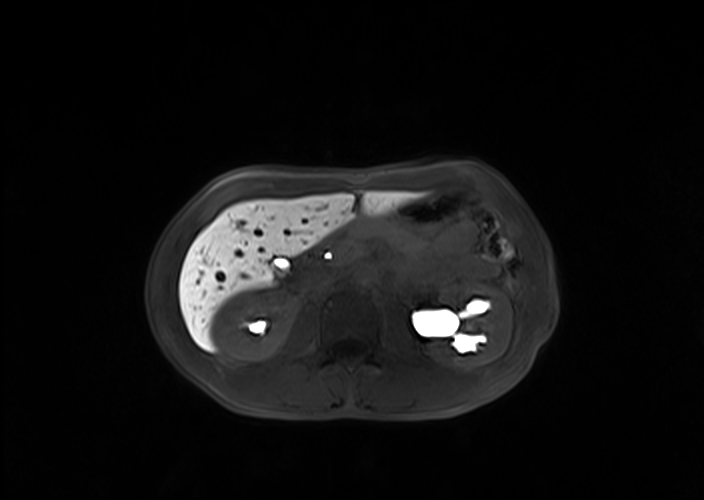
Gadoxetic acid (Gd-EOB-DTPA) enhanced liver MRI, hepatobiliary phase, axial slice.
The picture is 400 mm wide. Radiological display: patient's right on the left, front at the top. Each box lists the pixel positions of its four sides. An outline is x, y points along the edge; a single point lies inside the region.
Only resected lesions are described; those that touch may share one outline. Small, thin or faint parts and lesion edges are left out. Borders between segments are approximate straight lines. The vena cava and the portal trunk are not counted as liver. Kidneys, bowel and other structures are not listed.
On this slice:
- Liver: outline (340, 192) (357, 196) (347, 219) (304, 249) (301, 255) (272, 255) (269, 271) (273, 281) (244, 287) (224, 297) (209, 320) (209, 339) (215, 349) (206, 351) (200, 347) (190, 335) (180, 307) (180, 268) (192, 242) (226, 208) (238, 202) (299, 200) and outline (366, 192) (423, 192) (425, 197) (422, 197) (419, 201) (417, 199) (410, 201) (393, 213) (364, 215) (362, 213) (362, 196)
- Right paraspinal musculature: (310, 391)
- Left paraspinal musculature: (427, 389)
No resected lesion lies on this slice.